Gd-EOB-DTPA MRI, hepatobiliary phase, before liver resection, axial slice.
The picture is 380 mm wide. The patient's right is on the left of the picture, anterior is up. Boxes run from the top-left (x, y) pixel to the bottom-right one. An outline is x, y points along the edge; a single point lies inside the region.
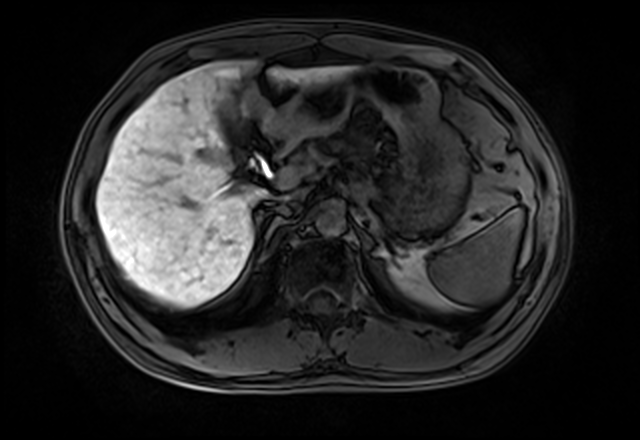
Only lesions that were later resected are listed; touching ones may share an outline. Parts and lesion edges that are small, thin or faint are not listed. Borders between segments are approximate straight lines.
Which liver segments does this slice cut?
Segments 3, 4, 5 and 6.
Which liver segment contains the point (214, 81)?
Segment 4.
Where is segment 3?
Outline 276,66 291,68 292,70 321,68 322,66 347,66 349,71 341,77 336,77 323,83 302,85 301,83 292,83 291,81 276,81 272,79 268,72 270,68 275,68.